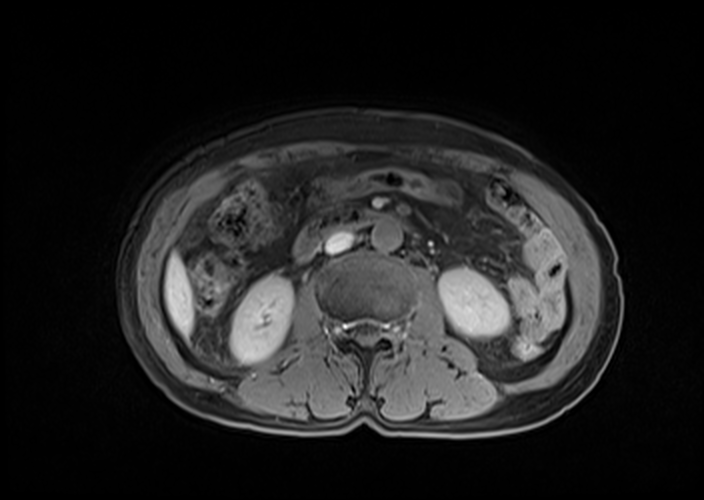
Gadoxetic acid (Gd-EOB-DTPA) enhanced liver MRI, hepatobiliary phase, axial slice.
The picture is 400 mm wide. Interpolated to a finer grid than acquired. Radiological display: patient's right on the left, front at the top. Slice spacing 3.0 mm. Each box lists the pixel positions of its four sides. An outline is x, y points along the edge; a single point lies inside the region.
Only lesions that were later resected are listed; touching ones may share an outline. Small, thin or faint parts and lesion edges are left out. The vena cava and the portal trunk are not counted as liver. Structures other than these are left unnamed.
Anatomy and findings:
- Liver: left=166, top=256, right=191, bottom=333
- Right paraspinal musculature: left=240, top=350, right=355, bottom=417
- Left paraspinal musculature: left=374, top=348, right=493, bottom=423